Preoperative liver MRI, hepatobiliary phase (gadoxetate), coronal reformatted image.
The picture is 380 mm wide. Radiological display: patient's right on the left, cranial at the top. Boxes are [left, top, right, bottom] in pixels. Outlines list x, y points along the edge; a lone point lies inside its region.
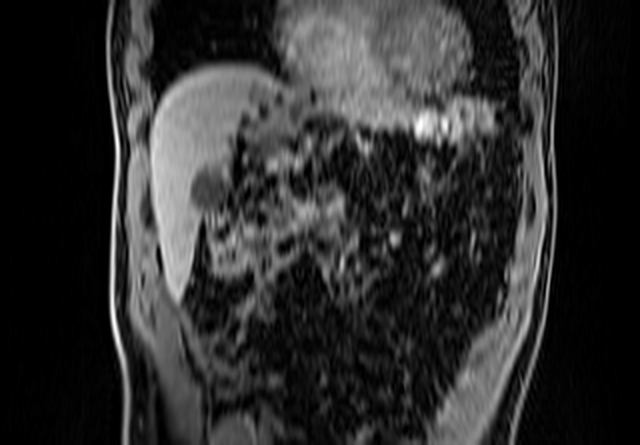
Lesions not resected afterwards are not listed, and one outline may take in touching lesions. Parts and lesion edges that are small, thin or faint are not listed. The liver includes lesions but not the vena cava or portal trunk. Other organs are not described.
The liver occupies outline 211,61 248,61 251,66 264,66 279,84 273,87 268,105 251,105 243,112 229,142 229,160 218,166 203,166 191,178 187,200 197,213 197,231 191,244 193,261 181,302 172,307 174,299 166,281 152,205 150,117 162,92 177,76 195,66 208,66. Focal liver lesion: [248, 81, 273, 105], measuring 17 mm on this slice.